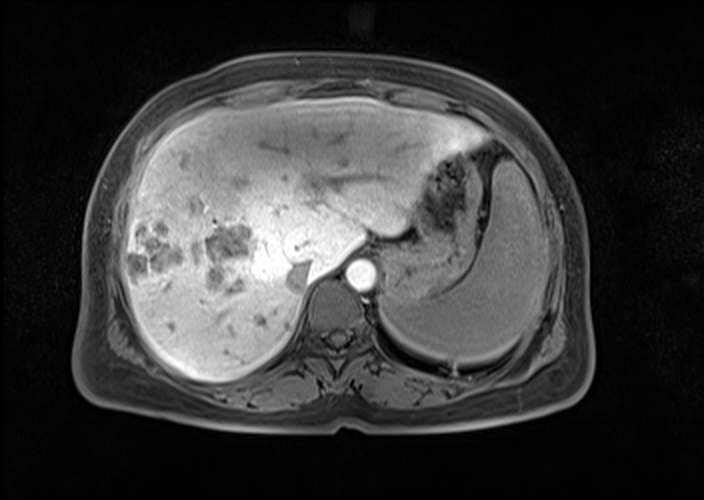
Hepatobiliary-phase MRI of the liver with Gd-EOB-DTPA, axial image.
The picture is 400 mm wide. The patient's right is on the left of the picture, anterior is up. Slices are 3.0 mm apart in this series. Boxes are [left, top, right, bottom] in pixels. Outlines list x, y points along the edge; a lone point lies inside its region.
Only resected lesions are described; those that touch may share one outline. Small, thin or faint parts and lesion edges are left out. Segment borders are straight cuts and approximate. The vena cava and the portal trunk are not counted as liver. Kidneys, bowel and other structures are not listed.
{"liver": "outline 324,96 371,96 398,106 441,110 475,122 485,130 485,141 435,168 403,233 388,237 366,231 361,247 309,287 310,266 299,259 293,264 287,283 301,292 301,307 285,345 273,357 229,379 202,379 174,369 144,339 120,265 130,194 144,160 172,128 210,106", "spleen": "outline 504,164 519,168 535,210 541,250 537,307 513,337 485,353 452,355 447,349 440,351 429,343 408,339 390,319 388,308 392,304 429,304 470,279 482,261 492,221 492,174", "focal liver lesion 1": "outline 156,222 169,228 169,233 161,239 171,242 181,252 183,261 173,271 150,271 130,281 126,250 134,245 134,230 138,226 151,228; located in S8; measuring 38 mm on this slice", "focal liver lesion 2": "outline 218,226 245,226 253,232 255,241 243,255 230,257 219,266 225,281 219,291 210,291 206,285 206,276 212,264 204,259 202,248 214,237 214,230 and outline 238,276 243,276 244,278 247,278 249,281 243,286 243,289 239,293 232,293 230,295 230,292 228,291 228,286 230,285 230,282 234,278 237,278; located in S8; measuring 42 mm on this slice (largest piece); darker than the surrounding parenchyma"}